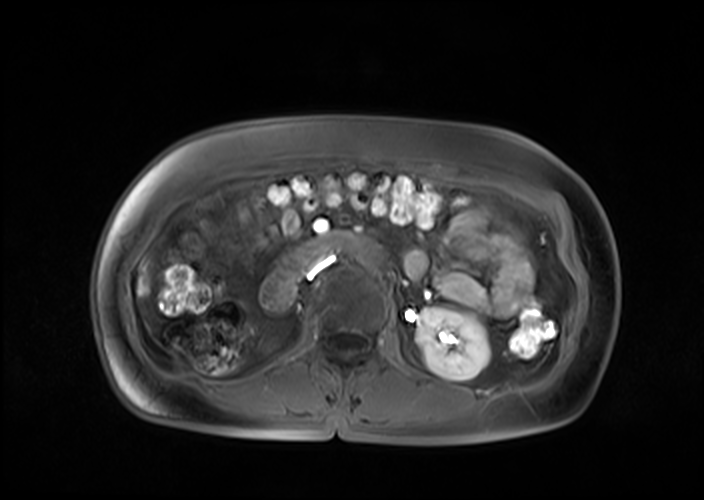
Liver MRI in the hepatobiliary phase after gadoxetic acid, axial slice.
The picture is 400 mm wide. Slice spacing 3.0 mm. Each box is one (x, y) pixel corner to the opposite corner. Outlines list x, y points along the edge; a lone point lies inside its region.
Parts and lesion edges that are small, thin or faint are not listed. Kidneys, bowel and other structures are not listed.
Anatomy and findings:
- Right paraspinal muscle group (erector spinae): (294, 387)
- Left paraspinal muscle group (erector spinae): (386, 395)